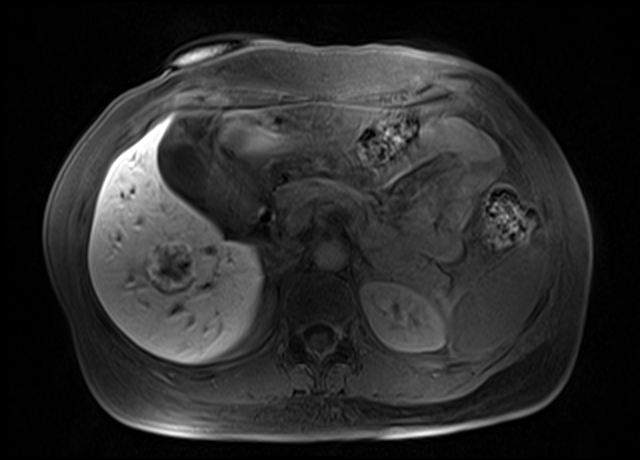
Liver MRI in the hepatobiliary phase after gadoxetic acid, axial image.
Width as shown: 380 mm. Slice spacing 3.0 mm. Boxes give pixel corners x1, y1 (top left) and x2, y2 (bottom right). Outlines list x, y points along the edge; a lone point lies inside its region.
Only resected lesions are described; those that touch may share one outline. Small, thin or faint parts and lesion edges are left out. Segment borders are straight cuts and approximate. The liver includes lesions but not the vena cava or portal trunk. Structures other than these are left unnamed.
The liver lies at x1=88 y1=120 x2=257 y2=363. Spleen: x1=450 y1=242 x2=545 y2=359. Right paraspinal muscle group (erector spinae): x1=184 y1=358 x2=313 y2=401. The left paraspinal muscle group (erector spinae) is seen at outline 364,348 375,350 414,374 436,378 444,372 467,375 445,393 425,397 408,397 405,391 401,395 354,395 347,385 337,391 326,385 330,370 336,366 347,364 359,374 366,367. Liver lesion: x1=148 y1=242 x2=195 y2=289, in S5 and S6, longest diameter 31 mm here.